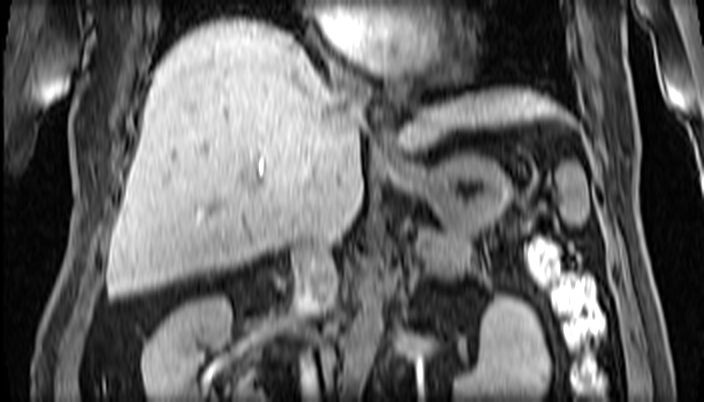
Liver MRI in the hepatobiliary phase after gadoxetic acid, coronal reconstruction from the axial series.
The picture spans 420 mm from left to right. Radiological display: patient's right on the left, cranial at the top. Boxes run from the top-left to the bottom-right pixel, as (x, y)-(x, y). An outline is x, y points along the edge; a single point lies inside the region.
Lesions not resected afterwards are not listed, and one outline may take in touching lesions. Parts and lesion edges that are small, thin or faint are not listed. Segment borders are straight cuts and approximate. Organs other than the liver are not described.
Segment I lies at outline (344, 121) (355, 121) (359, 126) (359, 174) (363, 194) (361, 204) (343, 234) (336, 240) (321, 240) (314, 230) (308, 229) (302, 215) (300, 187) (306, 184) (302, 177) (316, 169) (326, 137) (338, 131). Segment II is seen at outline (475, 95) (546, 95) (559, 114) (498, 125) (496, 130) (448, 130) (442, 140) (421, 145) (418, 150) (407, 150) (402, 144) (408, 126) (416, 126) (422, 116) (442, 111) (444, 106) (458, 106) (460, 101) (472, 101). Segment V lies at outline (131, 165) (315, 169) (297, 182) (299, 229) (284, 245) (267, 245) (258, 251) (233, 250) (230, 255) (203, 255) (203, 261) (235, 262) (215, 265) (213, 270) (147, 275) (145, 280) (119, 280) (117, 285) (108, 285) (110, 247). Segment VI is seen at outline (147, 276) (172, 276) (173, 280) (159, 280) (157, 285) (137, 285) (135, 290) (121, 290) (119, 295) (108, 295) (108, 286) (117, 286) (119, 281) (145, 281) and outline (233, 251) (256, 251) (257, 254) (256, 255) (247, 255) (244, 260) (237, 260) (236, 261) (234, 260) (203, 260) (202, 259) (203, 256) (230, 256). Segment VIII is seen at outline (207, 25) (263, 25) (265, 30) (276, 30) (307, 61) (321, 94) (329, 101) (327, 119) (335, 126) (325, 137) (316, 165) (132, 164) (146, 101) (162, 61) (181, 40).
No lesion that was later resected is cut by this slice.